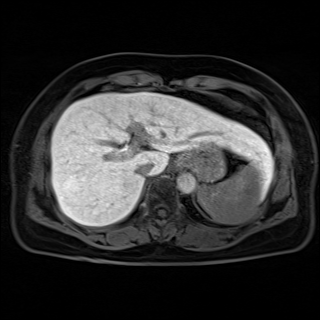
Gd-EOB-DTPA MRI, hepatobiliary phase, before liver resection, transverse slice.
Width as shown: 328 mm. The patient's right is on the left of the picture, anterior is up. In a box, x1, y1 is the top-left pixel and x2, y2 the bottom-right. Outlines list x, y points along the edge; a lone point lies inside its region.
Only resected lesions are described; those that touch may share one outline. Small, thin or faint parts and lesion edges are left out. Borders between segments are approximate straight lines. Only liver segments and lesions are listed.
Segment 1: outline 147,150 158,150 169,155 169,162 159,174 148,174 148,172 154,166 152,162 142,164 138,163 137,155. Segment 2 is seen at outline 143,92 188,100 223,117 241,122 262,136 273,156 273,173 264,200 259,199 261,191 259,168 240,153 232,152 215,144 173,153 151,147 148,132 145,129. Segment 4 occupies outline 103,91 124,94 142,92 144,129 147,132 148,144 135,149 62,116 64,110 70,104 86,96. Segment 7 lies at outline 132,170 136,170 139,174 143,175 144,183 135,204 121,220 104,226 89,226 70,219 61,210 55,196 52,180. Segment 8 is seen at outline 62,117 137,150 136,160 139,165 138,169 53,180 51,178 51,132 55,123.
No lesion that was later resected is cut by this slice.